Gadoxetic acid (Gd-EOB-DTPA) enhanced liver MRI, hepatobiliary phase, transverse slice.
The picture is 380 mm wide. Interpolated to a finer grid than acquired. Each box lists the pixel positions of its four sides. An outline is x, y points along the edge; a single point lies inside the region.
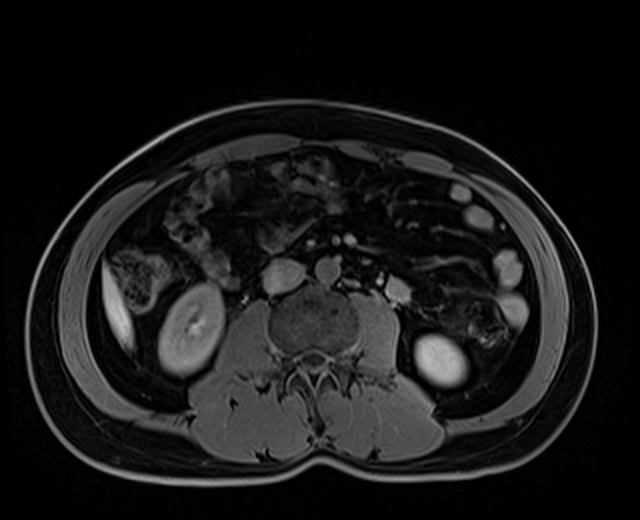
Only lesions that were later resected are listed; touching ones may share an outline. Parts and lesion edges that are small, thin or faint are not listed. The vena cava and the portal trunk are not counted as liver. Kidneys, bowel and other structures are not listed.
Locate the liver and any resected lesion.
The liver is seen at outline (104, 270) (109, 272) (109, 275) (111, 276) (115, 287) (117, 288) (117, 293) (119, 294) (119, 299) (121, 300) (121, 307) (125, 310) (125, 315) (129, 320) (129, 327) (131, 328) (131, 339) (129, 341) (120, 339) (120, 336) (116, 333) (116, 330) (110, 321) (108, 308) (106, 307) (106, 302) (104, 301) (104, 284) (102, 283).
No lesion that was later resected is cut by this slice.